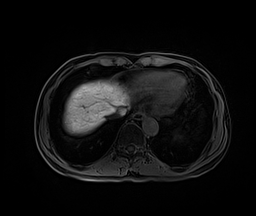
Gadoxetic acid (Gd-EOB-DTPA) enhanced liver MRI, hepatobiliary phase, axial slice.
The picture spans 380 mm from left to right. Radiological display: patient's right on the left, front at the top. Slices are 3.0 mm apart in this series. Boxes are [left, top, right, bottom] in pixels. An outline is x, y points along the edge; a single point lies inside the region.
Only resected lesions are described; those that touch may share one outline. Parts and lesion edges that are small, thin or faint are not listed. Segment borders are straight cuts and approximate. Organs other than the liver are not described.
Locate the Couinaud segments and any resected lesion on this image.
Segment II: (121, 94). Segment IV: (102, 92). Segment VII lies at (73, 127). Segment VIII lies at (80, 108).
No resected lesion lies on this slice.